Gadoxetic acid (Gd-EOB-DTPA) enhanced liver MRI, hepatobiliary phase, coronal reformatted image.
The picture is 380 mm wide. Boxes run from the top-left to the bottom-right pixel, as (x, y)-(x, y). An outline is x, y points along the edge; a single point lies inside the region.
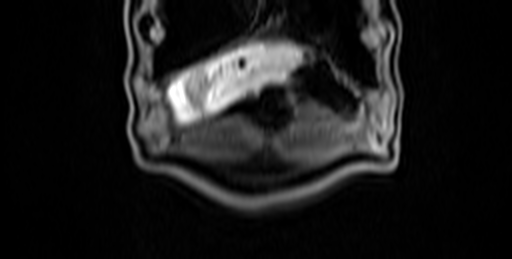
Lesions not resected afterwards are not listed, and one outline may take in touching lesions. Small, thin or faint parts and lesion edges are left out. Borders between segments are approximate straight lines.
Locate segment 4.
Outline (198, 61) (201, 61) (201, 116) (193, 118) (195, 124) (192, 120) (189, 124) (174, 124) (186, 118) (172, 116) (178, 106) (172, 104) (174, 94) (168, 87) (168, 78) (179, 73) (192, 73) (192, 65).
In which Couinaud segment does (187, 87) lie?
Segment 4.
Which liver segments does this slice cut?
Segments 2, 3 and 4.
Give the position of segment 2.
Outline (255, 36) (282, 36) (289, 45) (307, 49) (303, 53) (305, 59) (299, 61) (298, 68) (290, 68) (284, 80) (268, 88) (262, 84) (257, 88) (202, 88) (202, 61) (218, 57) (220, 53) (232, 53).